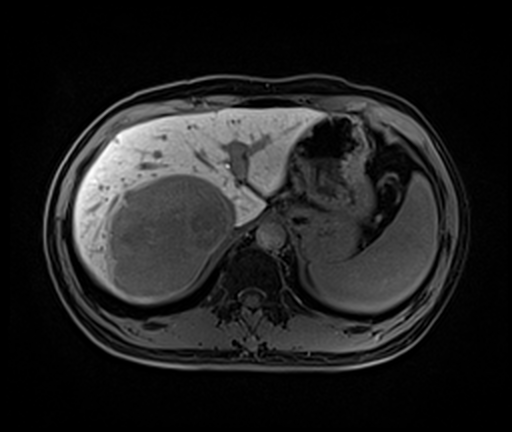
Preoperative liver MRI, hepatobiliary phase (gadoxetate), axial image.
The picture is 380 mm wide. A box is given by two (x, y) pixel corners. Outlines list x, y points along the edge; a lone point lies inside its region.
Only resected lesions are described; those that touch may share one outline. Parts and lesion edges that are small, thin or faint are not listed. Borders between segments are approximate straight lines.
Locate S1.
Outline (226, 182) (235, 182) (251, 188) (263, 198) (265, 207) (253, 219) (238, 225) (234, 206) (222, 193) (222, 186).
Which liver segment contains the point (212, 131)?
S4.
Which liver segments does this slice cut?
S1, S3, S4, S7 and S8.
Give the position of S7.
Outline (78, 198) (233, 210) (233, 227) (227, 232) (227, 237) (219, 242) (217, 249) (199, 270) (195, 279) (181, 293) (157, 301) (130, 301) (106, 287) (80, 255) (74, 231) (74, 214).
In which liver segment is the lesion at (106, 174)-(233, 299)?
S7, extending into S8.
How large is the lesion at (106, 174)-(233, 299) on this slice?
About 107 mm.
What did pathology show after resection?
Hepatocellular carcinoma.